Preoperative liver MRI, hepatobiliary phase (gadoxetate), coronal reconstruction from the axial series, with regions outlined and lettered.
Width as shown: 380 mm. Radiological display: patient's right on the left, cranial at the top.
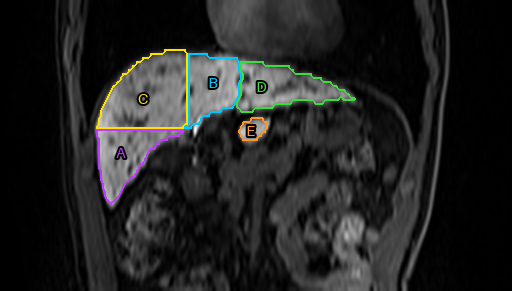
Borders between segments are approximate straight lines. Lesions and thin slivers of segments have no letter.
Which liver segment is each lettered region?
A: segment V
B: segment IV
C: segment VIII
D: segment II
E: segment I